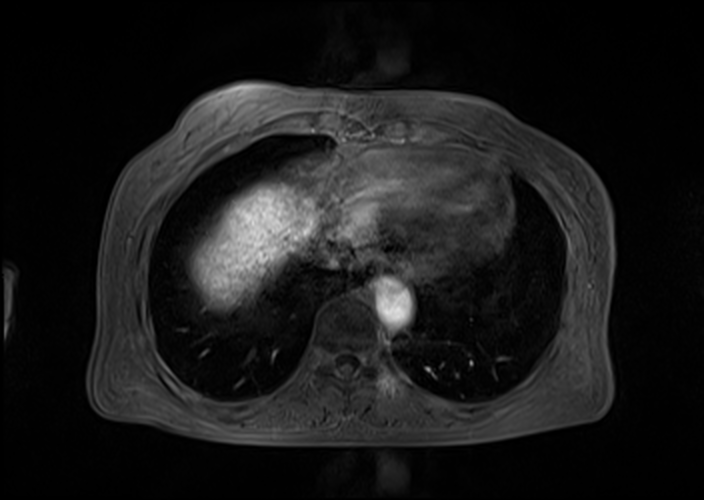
Hepatobiliary-phase MRI of the liver with Gd-EOB-DTPA, axial image.
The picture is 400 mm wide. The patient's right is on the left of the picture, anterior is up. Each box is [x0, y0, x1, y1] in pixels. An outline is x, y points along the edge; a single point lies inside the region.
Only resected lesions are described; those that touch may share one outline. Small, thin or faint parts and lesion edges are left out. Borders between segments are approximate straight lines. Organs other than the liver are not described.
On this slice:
- Segment IV (left medial section): outline 270,184 289,186 303,194 311,202 313,206 313,223 311,229 305,235 252,191 258,186 269,186
- Segment VII (right posterior section, superior): outline 248,270 263,270 263,273 257,283 239,301 231,305 212,303 198,281 198,274
- Segment VIII (right anterior section, superior): outline 250,192 303,235 295,238 293,247 279,263 267,269 196,273 194,258 200,246 214,233 232,202
No resected lesion lies on this slice.